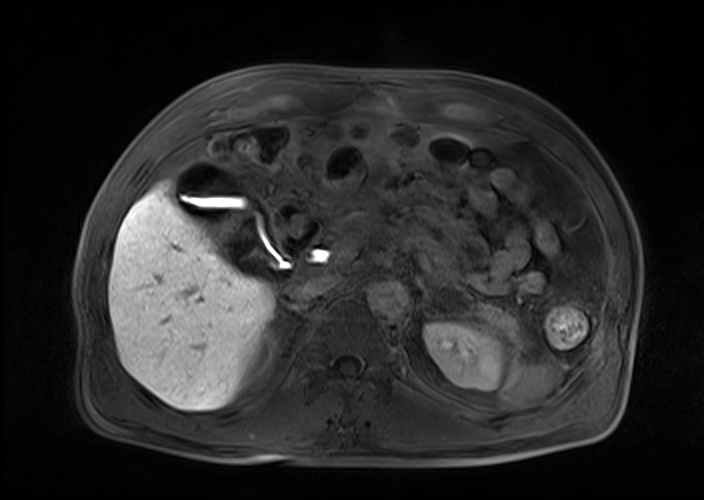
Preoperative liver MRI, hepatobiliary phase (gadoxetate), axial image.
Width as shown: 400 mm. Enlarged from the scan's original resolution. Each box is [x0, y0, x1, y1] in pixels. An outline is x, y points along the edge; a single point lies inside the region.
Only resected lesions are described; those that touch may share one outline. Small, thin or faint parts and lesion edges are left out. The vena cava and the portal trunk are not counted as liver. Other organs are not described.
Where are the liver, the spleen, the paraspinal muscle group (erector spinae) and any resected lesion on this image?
The liver is seen at [110, 190, 271, 409]. The spleen is seen at [506, 366, 557, 401]. The right paraspinal muscle group (erector spinae) is seen at (288, 416). Left paraspinal muscle group (erector spinae): [350, 384, 497, 445].
This slice passes through no resected lesion.